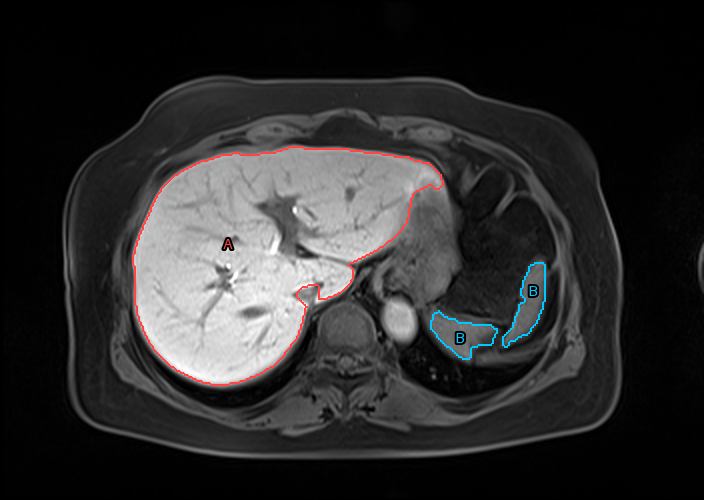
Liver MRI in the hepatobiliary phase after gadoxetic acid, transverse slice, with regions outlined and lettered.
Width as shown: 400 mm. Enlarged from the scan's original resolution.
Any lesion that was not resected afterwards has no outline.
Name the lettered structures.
A: liver
B: spleen